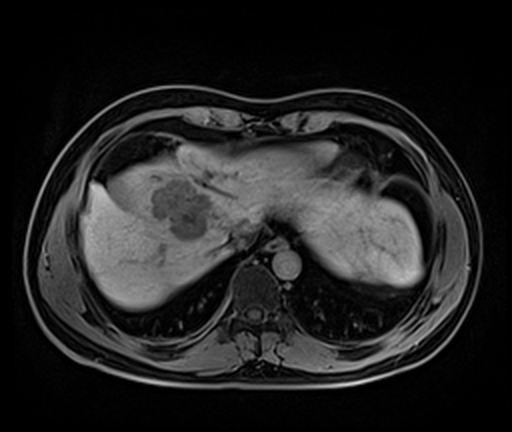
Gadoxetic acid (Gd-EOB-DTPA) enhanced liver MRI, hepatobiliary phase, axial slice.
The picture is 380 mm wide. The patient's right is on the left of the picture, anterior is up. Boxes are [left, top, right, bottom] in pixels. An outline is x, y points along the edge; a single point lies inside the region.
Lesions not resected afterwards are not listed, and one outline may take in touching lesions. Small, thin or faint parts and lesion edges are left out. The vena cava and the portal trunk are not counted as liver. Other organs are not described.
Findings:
- Liver: outline 186,144 228,160 254,150 299,148 317,164 314,180 397,202 419,232 419,277 407,287 356,283 330,271 291,221 264,209 261,223 234,219 205,265 169,299 149,307 112,303 80,255 78,212 86,180 95,180 120,206 131,208 130,186 122,174 175,158
- Focal liver lesion: outline 166,180 185,180 198,194 209,196 211,209 207,210 207,231 203,237 180,239 170,231 171,219 158,219 152,215 150,196; 51 mm across on this slice; hypointense to the surrounding liver